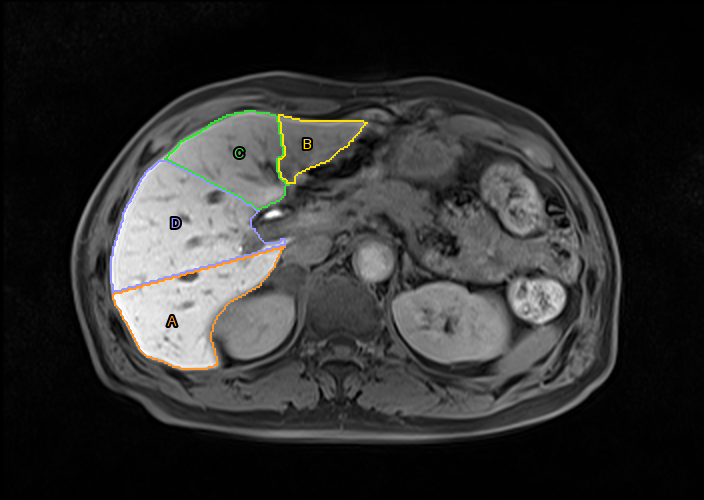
Gadoxetic acid (Gd-EOB-DTPA) enhanced liver MRI, hepatobiliary phase, transverse slice, with lettered outlines.
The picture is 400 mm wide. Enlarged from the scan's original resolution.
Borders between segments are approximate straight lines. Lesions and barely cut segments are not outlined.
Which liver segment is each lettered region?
A: segment VI
B: segment III
C: segment IV
D: segment V